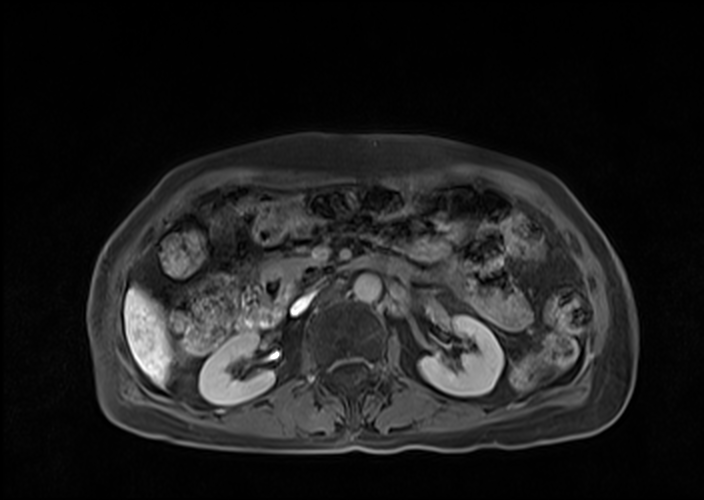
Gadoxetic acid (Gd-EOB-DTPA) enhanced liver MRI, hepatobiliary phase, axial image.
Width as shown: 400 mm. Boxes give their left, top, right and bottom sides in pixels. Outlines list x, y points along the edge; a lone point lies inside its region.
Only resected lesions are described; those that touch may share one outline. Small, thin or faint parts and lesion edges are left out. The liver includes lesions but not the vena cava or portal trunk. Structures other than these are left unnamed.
The liver is seen at left=124, top=284, right=171, bottom=385. The right paraspinal muscle group lies at left=224, top=394, right=345, bottom=435. The left paraspinal muscle group lies at left=364, top=394, right=483, bottom=431.
This slice passes through no resected lesion.